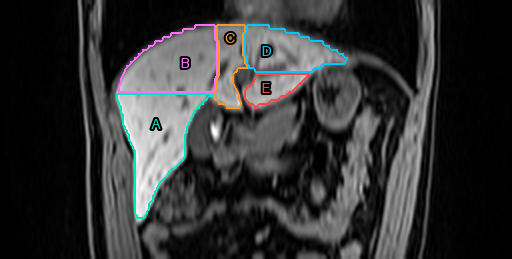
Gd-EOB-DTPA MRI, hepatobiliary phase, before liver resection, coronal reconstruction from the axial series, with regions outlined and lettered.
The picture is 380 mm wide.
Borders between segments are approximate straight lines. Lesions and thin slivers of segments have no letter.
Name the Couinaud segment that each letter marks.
A: S5
B: S8
C: S4
D: S2
E: S3